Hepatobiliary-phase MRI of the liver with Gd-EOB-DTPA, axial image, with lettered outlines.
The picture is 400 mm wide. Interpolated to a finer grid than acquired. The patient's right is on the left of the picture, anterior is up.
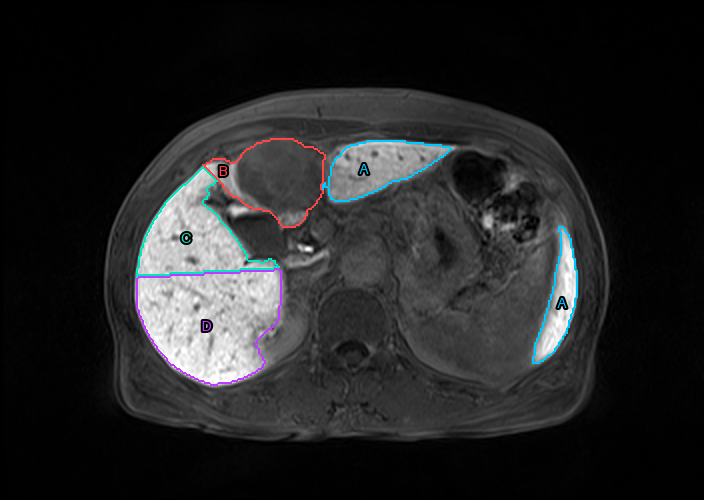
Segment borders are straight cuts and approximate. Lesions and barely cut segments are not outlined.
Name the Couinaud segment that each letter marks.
A: segment III
B: segment IV
C: segment V
D: segment VI